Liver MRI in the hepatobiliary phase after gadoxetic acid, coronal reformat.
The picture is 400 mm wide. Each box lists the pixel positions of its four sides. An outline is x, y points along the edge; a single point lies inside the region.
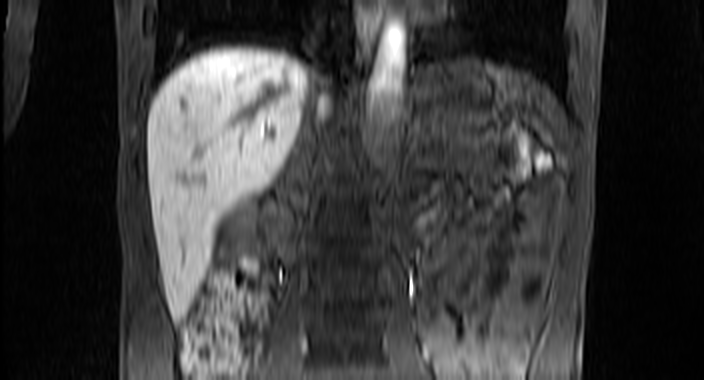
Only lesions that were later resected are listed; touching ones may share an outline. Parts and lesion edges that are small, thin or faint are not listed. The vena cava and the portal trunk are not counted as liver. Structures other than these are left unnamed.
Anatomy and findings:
- Liver: left=146, top=48, right=303, bottom=321
- Spleen: outline (527, 90) (536, 90) (539, 95) (544, 95) (547, 100) (552, 100) (557, 111) (564, 111) (565, 114) (561, 117) (561, 120) (569, 130) (549, 131) (548, 122) (540, 120) (538, 114) (540, 101) (534, 94) (527, 94)